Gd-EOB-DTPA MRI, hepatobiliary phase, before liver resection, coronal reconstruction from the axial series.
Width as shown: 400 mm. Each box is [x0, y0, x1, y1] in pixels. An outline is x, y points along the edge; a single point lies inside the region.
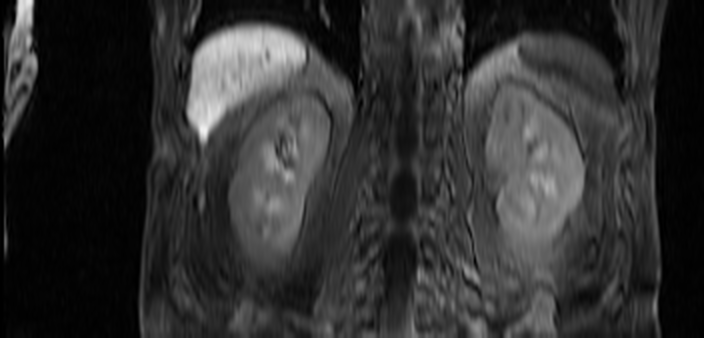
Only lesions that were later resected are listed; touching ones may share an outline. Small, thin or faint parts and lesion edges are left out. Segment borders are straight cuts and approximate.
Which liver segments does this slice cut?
Segment VII.
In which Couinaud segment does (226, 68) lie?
Segment VII.
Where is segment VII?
Outline 245,21 270,21 272,26 284,26 300,37 303,61 299,72 281,83 253,89 248,99 229,105 221,120 213,120 210,126 195,126 186,101 198,43 222,32 225,26 243,26.